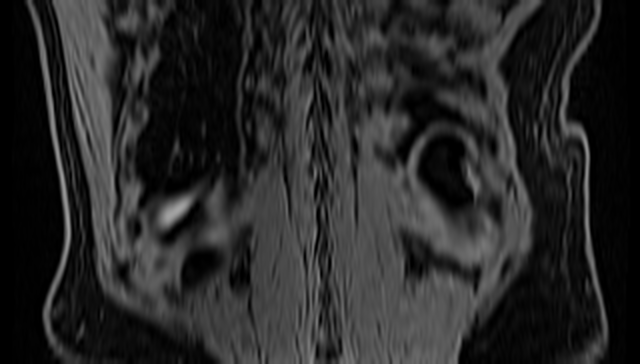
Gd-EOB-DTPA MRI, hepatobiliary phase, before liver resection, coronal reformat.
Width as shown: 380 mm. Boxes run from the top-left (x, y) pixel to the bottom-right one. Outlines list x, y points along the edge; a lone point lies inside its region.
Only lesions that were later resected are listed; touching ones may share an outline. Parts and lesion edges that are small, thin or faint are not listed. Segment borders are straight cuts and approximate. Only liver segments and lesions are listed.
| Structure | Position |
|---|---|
| S6 | outline 173,192 198,192 199,195 191,198 195,205 185,208 181,213 181,221 177,223 177,226 164,226 164,218 160,208 176,207 178,205 172,195 |